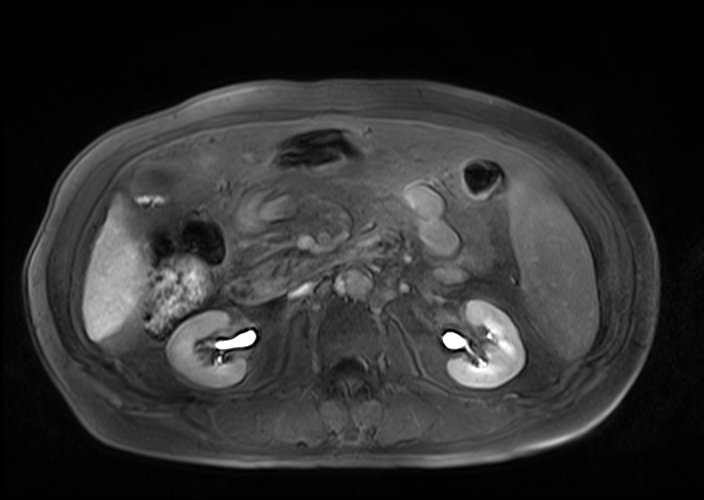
Hepatobiliary-phase MRI of the liver with Gd-EOB-DTPA, transverse slice.
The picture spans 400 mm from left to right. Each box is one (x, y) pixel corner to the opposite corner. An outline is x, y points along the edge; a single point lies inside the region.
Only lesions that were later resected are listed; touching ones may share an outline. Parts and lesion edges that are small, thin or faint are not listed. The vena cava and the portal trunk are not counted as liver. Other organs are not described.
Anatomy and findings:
- Liver: outline 112,206 117,208 123,225 139,248 145,264 145,283 133,298 135,305 121,329 101,341 94,341 84,329 84,284 88,283 96,244 106,229
- Spleen: outline 524,178 543,182 557,196 581,234 591,262 595,331 591,341 575,353 560,351 552,332 546,329 544,316 540,315 540,308 526,285 520,256 512,239 512,200
- Right back muscle group (paraspinal): (292, 417)
- Left back muscle group (paraspinal): (402, 416)
No resected lesion lies on this slice.